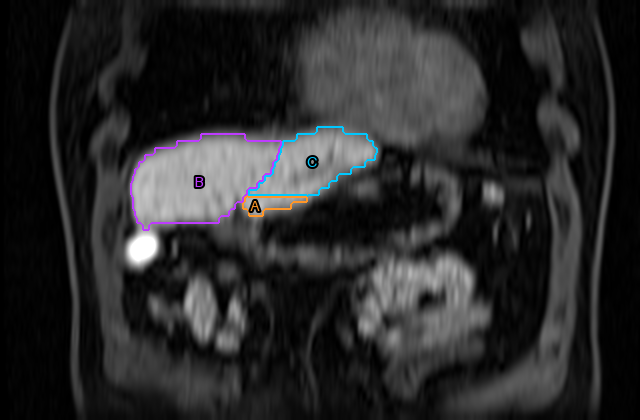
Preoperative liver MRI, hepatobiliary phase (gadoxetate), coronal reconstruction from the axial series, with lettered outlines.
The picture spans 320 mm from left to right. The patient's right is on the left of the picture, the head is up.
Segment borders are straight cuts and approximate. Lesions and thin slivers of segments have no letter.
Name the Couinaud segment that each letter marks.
A: Couinaud segment III
B: Couinaud segment IV
C: Couinaud segment II